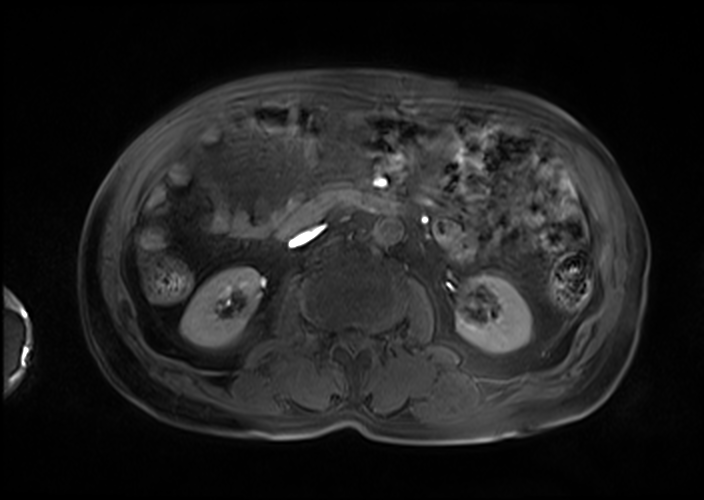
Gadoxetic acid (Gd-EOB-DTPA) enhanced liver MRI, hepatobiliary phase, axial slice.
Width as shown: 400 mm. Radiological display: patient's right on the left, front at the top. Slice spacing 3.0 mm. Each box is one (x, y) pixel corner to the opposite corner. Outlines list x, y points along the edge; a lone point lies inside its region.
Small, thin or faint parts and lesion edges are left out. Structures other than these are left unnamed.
The right paraspinal musculature occupies (232, 352) to (345, 413). The left paraspinal musculature is seen at (366, 354) to (479, 421).